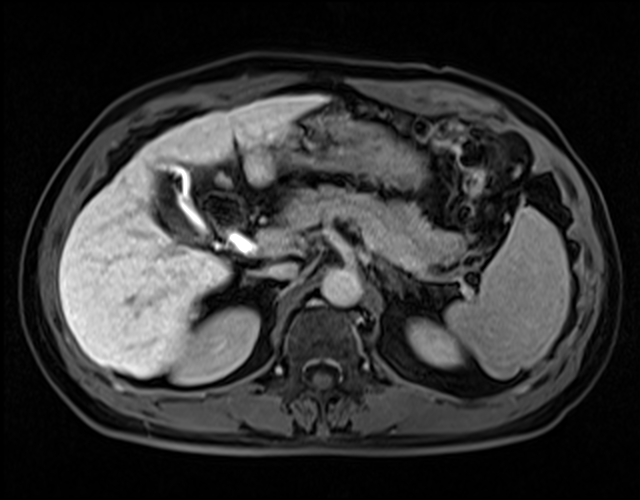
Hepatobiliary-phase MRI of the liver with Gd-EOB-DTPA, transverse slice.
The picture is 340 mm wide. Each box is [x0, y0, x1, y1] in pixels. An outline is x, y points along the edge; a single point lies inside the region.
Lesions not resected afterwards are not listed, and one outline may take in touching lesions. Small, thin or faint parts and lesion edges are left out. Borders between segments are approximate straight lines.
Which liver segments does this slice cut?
S3, S4, S5 and S6.
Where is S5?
Outline 132,160 151,172 149,215 155,225 174,244 217,258 225,271 128,273 94,269 60,273 62,254 76,218.
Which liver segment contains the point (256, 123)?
S3.